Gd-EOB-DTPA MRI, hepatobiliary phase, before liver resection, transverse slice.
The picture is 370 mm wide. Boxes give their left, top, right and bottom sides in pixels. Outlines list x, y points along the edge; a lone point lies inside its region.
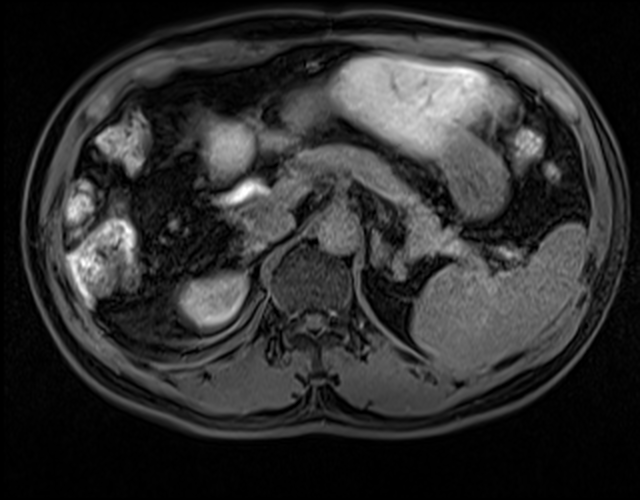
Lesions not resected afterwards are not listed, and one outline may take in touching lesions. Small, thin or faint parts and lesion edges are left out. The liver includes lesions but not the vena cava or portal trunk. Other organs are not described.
The liver occupies outline (222, 122) (243, 124) (251, 134) (253, 157) (239, 171) (222, 171) (210, 159) (208, 140) (214, 128) and outline (360, 58) (389, 58) (424, 66) (471, 70) (491, 88) (491, 97) (460, 119) (437, 149) (414, 149) (386, 137) (358, 119) (336, 97) (334, 90) (342, 70). Spleen: outline (572, 224) (583, 232) (577, 283) (553, 317) (540, 323) (525, 341) (497, 359) (477, 363) (444, 359) (420, 343) (412, 329) (412, 318) (426, 288) (440, 272) (453, 266) (476, 280) (499, 284) (510, 276) (521, 274) (550, 234).
No lesion that was later resected is cut by this slice.